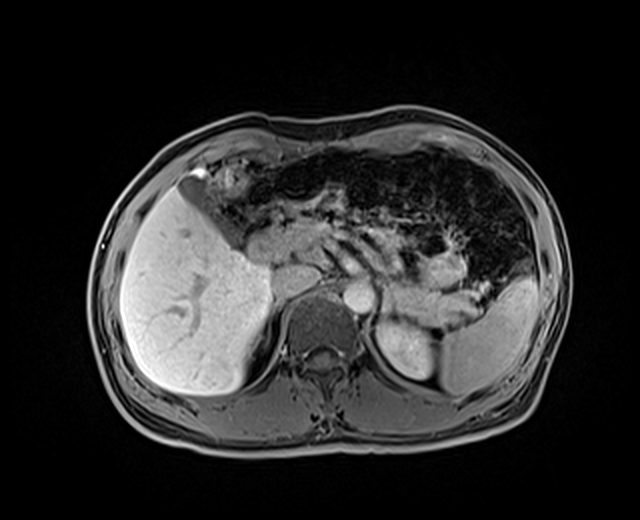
Liver MRI in the hepatobiliary phase after gadoxetic acid, axial image.
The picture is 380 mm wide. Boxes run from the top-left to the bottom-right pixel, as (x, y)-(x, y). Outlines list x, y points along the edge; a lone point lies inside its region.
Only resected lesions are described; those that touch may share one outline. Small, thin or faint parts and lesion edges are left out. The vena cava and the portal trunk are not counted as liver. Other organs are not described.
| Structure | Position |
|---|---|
| liver | outline (172, 186) (177, 188) (184, 204) (203, 214) (217, 228) (230, 248) (267, 268) (271, 303) (245, 350) (241, 362) (241, 385) (235, 391) (219, 395) (184, 395) (164, 389) (140, 369) (124, 337) (120, 313) (124, 262) (142, 220) |
| spleen | outline (520, 280) (529, 280) (535, 286) (535, 307) (519, 349) (485, 383) (454, 393) (444, 385) (442, 377) (446, 340) (479, 322) (500, 299) (506, 286) |
No resected lesion lies on this slice.